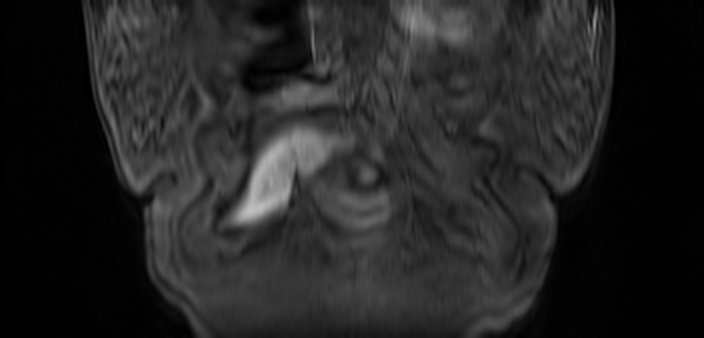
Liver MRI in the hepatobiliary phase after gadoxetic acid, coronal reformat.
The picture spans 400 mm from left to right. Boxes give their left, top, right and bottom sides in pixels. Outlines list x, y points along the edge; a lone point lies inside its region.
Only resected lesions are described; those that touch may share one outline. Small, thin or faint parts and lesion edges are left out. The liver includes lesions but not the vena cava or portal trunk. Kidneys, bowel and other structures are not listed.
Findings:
- Liver: outline (279, 132) (326, 132) (329, 137) (346, 137) (351, 146) (342, 152) (333, 152) (308, 179) (304, 173) (295, 173) (287, 204) (273, 207) (279, 212) (278, 216) (270, 216) (268, 221) (229, 221) (236, 202) (250, 194) (248, 175) (256, 162) (258, 149)
This slice passes through no resected lesion.